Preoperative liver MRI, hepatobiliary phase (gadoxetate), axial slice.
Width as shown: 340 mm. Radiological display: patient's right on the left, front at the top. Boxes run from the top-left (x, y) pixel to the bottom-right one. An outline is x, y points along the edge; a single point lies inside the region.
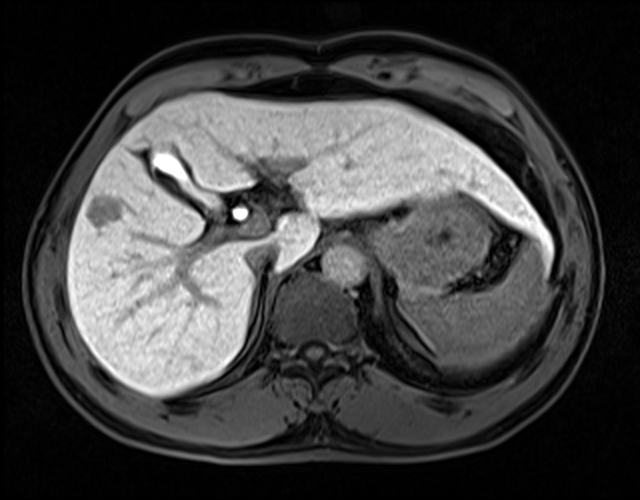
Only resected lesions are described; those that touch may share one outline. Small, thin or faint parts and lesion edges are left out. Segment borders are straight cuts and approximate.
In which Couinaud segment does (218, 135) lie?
Segment IV (left medial section).
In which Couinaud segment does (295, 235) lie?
Segment I (caudate lobe).
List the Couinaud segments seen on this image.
Segments I, III, IV, VII and VIII.
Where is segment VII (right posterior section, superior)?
Outline 214,258 243,258 253,280 245,333 235,355 217,375 171,393 146,393 118,379 94,355 78,329 68,293 68,268.
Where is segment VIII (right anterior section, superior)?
Outline 120,142 133,150 158,186 201,216 203,231 214,242 249,242 251,245 243,257 68,267 72,230 90,182 108,152.
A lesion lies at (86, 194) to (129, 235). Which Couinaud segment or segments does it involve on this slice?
Segment VIII.
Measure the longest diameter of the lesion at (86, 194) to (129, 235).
About 24 mm.
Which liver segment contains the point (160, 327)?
Segment VII (right posterior section, superior).